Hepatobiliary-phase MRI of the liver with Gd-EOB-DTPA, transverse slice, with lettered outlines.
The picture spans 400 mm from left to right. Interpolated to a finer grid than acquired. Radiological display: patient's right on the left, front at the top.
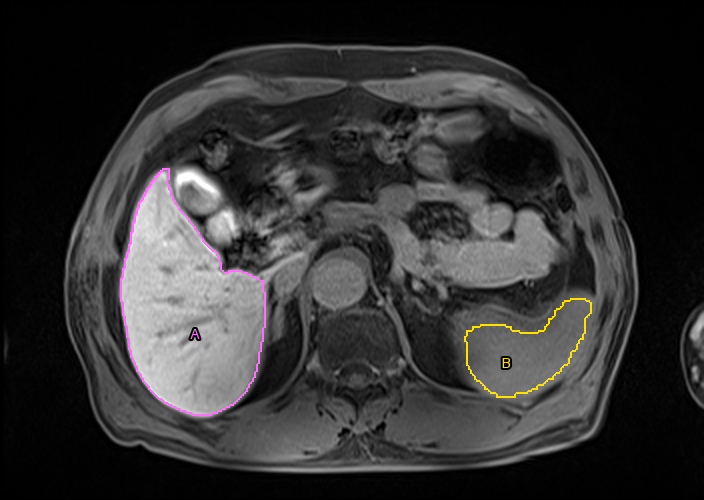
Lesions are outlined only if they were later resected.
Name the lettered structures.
A: liver
B: spleen